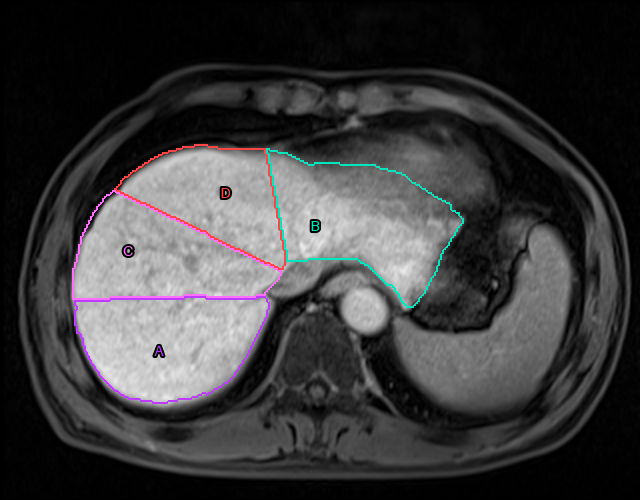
Liver MRI in the hepatobiliary phase after gadoxetic acid, transverse slice, with regions outlined and lettered.
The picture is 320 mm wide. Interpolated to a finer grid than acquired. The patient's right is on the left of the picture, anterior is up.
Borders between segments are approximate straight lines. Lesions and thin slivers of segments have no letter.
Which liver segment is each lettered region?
A: segment VII
B: segment II
C: segment VIII
D: segment IV